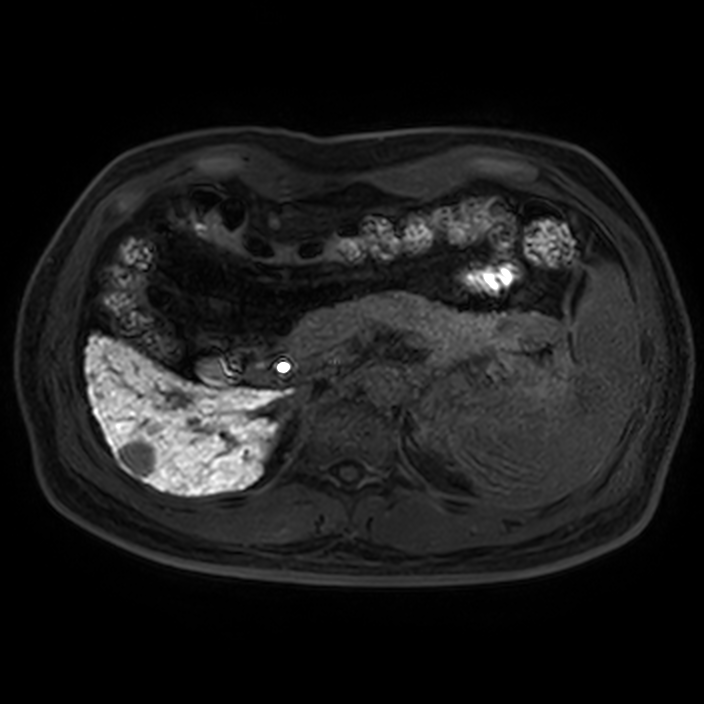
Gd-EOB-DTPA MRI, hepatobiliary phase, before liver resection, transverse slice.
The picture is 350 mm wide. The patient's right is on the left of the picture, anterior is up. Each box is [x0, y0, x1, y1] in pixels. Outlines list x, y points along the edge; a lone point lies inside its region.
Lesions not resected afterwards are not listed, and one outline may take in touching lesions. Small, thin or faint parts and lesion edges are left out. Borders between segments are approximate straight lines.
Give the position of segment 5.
Outline 92,338 105,338 129,348 174,380 210,388 287,388 293,393 272,397 271,403 250,411 243,419 116,457 88,393 86,348.
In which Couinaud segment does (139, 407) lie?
Segment 5.
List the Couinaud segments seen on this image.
Segments 5 and 6.